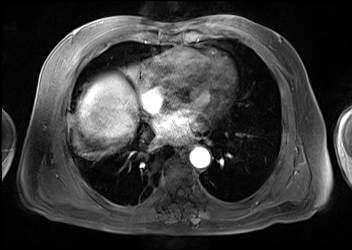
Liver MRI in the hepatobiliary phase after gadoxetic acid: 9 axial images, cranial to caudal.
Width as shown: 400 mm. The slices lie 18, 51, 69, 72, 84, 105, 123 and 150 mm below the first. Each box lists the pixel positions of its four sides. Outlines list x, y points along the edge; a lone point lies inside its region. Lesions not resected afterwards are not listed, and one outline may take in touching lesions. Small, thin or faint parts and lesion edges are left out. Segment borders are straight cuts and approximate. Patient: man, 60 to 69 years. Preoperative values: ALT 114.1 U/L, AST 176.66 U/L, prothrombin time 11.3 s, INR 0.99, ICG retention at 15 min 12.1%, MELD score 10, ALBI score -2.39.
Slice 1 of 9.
Seen here: S8.
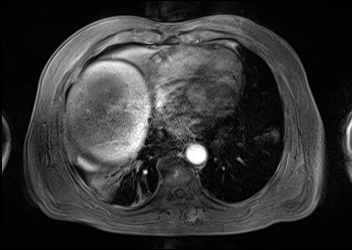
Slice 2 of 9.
Seen here: S8. Liver lesion at left=70, top=70, right=135, bottom=151, lying in S8, longest diameter 97 mm here, hypointense to the surrounding liver.
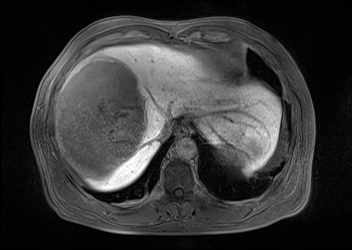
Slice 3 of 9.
Seen here: S2, S4, S7 and S8. Liver lesion at left=58, top=56, right=148, bottom=178, lying in S8, 140 mm across on this slice, hypointense relative to the liver.
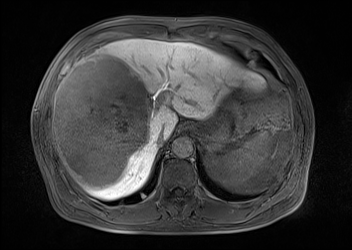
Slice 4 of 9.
Seen here: S1, S2, S4, S7 and S8. Liver lesion at left=55, top=52, right=150, bottom=189, located in S8, longest diameter 158 mm here, hypointense relative to the liver.
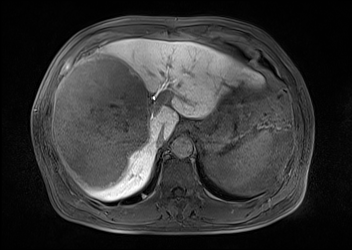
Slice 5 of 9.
Seen here: S1, S2, S4, S7 and S8. Liver lesion at left=55, top=53, right=150, bottom=187, lying in S8, measuring 154 mm on this slice, darker than the surrounding parenchyma.
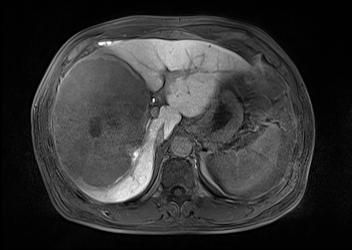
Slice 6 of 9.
Seen here: S1, S3, S4, S5 and S6. Liver lesion at left=54, top=52, right=149, bottom=186, in S5, 154 mm across on this slice, hypointense to the surrounding liver.
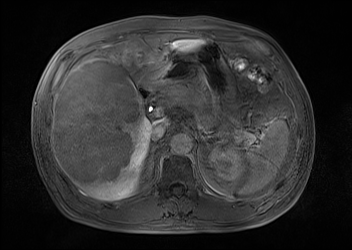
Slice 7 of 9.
Seen here: S3, S5 and S6. Liver lesion at left=54, top=60, right=144, bottom=182, lying in S5, longest diameter 140 mm here, darker than the surrounding parenchyma.
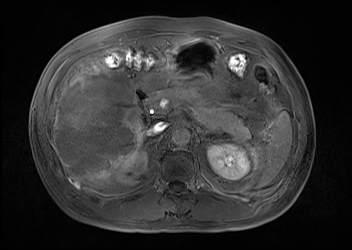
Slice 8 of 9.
Seen here: S5 and S6. Liver lesion at left=55, top=73, right=135, bottom=187, in S5, measuring 135 mm on this slice.
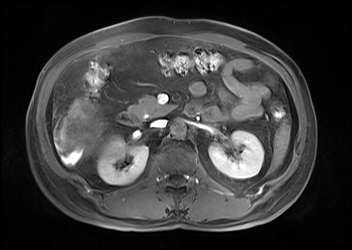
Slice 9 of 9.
Seen here: S5. Liver lesion at left=53, top=100, right=100, bottom=164, located in S5, longest diameter 75 mm here.
Impression: liver lesion in S5 and S8, up to 158 mm across; later resected. Pathology result on record: hepatocellular carcinoma.
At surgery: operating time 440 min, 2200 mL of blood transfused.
Outcome: no grade B/C post-hepatectomy liver failure.